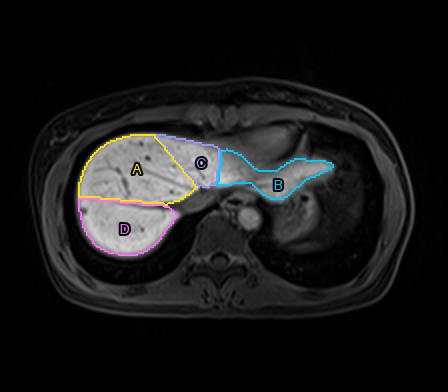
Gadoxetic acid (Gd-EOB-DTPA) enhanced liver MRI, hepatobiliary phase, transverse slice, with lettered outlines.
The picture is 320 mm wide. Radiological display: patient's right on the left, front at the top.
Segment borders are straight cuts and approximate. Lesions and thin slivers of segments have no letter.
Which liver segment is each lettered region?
A: segment VIII
B: segment II
C: segment IV
D: segment VII